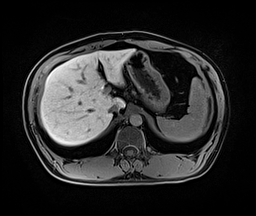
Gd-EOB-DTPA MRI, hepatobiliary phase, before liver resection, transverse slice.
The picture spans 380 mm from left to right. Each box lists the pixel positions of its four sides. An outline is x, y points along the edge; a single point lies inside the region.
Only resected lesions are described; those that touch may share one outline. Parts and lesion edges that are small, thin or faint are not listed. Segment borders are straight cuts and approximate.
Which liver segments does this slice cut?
Segments I, III, IV, VII and VIII.
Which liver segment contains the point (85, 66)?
Segment IV.
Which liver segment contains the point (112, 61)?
Segment III.
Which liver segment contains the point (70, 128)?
Segment VII.